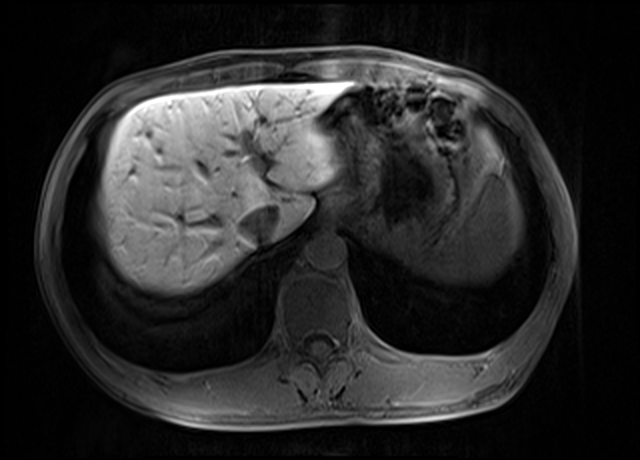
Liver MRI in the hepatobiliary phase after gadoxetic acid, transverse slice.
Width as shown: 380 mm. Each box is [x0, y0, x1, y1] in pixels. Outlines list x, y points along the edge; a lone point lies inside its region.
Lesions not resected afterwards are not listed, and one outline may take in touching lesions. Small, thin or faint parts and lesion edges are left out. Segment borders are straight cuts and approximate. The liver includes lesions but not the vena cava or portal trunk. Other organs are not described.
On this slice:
- Liver: outline 336,82 345,84 343,89 313,118 317,133 329,146 333,173 305,192 315,205 295,229 276,235 276,208 254,207 237,222 237,231 245,240 237,261 211,281 177,293 142,287 118,269 102,223 100,190 112,136 130,110 172,94 258,84
- Spleen: outline 492,178 497,178 507,190 511,240 507,261 495,271 477,277 430,277 430,264 446,253 446,248 464,229
No resected lesion lies on this slice.